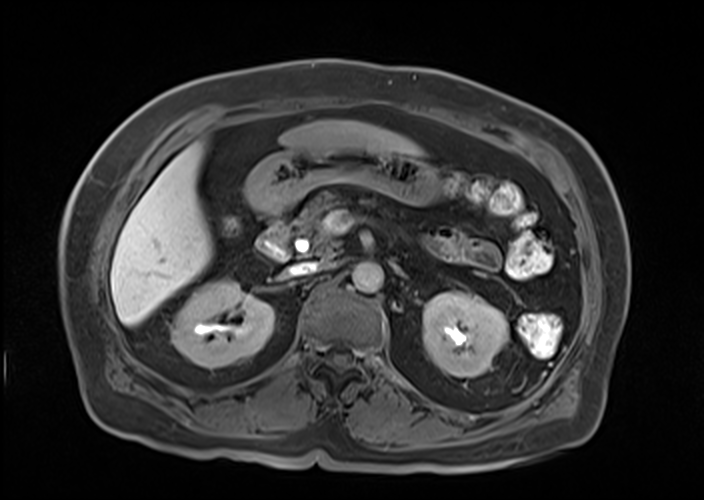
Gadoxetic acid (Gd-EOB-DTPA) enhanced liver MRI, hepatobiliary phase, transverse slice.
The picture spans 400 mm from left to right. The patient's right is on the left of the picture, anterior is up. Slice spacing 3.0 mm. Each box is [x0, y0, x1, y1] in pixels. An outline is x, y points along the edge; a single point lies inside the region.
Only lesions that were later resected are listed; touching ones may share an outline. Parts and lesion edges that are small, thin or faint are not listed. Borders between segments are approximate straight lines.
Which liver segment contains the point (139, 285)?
Segment VI.
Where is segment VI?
Outline 114,258 211,258 211,261 191,283 174,291 135,327 126,327 118,319 112,299 110,272.
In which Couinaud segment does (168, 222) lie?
Segment V.
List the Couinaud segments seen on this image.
Segments III, V and VI.